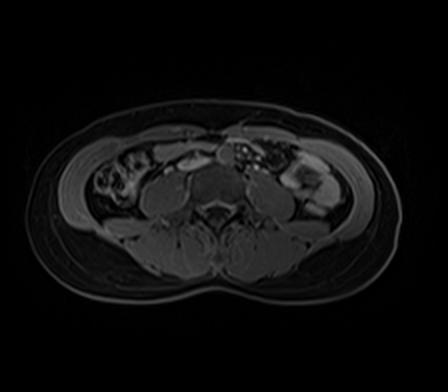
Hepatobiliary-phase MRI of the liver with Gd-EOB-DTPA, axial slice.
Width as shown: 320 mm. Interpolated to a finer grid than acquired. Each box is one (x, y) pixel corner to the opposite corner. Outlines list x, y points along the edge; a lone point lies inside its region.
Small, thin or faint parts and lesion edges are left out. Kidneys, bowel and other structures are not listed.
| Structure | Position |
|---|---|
| right back muscle group (paraspinal) | (126, 226) to (209, 279) |
| left back muscle group (paraspinal) | (224, 228) to (305, 281) |